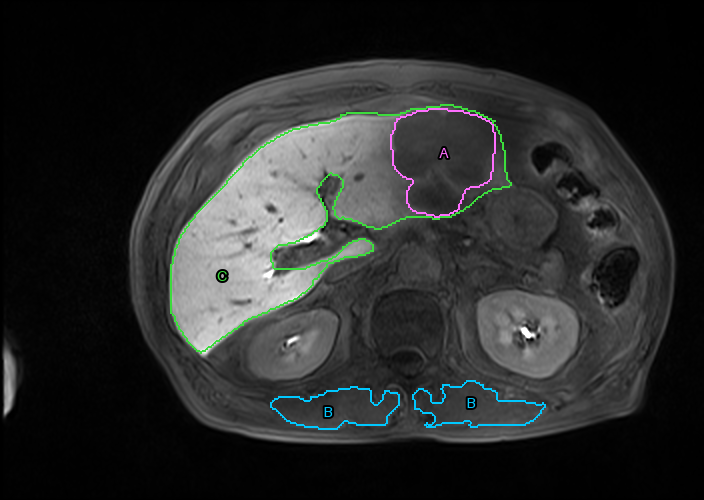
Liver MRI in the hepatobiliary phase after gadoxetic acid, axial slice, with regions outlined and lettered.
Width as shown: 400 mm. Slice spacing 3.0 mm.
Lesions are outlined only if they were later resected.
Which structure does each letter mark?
A: lesion (later resected)
B: paraspinal muscle group (erector spinae)
C: liver